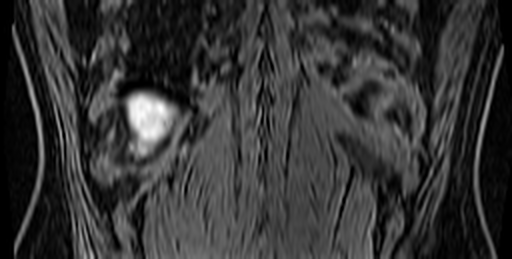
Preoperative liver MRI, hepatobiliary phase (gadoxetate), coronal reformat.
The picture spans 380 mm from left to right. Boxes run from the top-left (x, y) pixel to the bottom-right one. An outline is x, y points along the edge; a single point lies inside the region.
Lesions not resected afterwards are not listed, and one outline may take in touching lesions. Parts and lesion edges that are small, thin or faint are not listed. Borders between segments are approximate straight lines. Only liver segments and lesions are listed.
Segment VI: (149, 117).
No lesion that was later resected is cut by this slice.